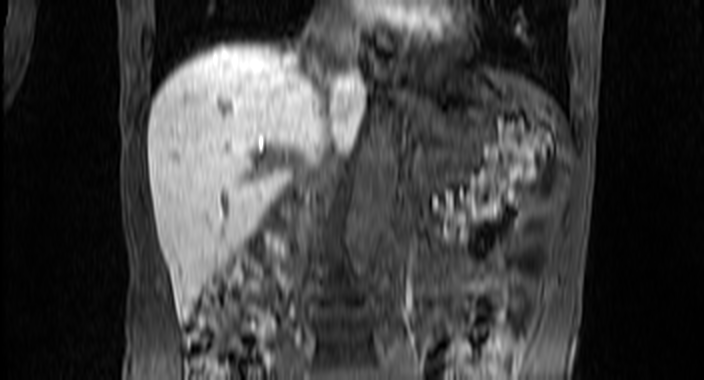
Hepatobiliary-phase MRI of the liver with Gd-EOB-DTPA, coronal reformat.
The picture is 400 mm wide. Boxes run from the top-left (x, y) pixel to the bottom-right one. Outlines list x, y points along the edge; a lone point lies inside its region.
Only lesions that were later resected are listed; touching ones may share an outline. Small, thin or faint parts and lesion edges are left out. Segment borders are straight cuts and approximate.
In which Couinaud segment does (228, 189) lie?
Segment V.
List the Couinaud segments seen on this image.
Segments I, V, VI and VIII.
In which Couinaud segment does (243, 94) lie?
Segment VIII.